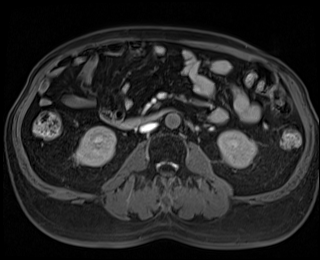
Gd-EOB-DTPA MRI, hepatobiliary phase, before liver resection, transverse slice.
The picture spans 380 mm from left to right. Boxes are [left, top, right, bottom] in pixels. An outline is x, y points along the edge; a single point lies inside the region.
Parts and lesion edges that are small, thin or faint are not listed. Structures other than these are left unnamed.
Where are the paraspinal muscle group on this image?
The right paraspinal muscle group occupies [106, 186, 159, 220]. The left paraspinal muscle group is seen at [173, 186, 227, 220].